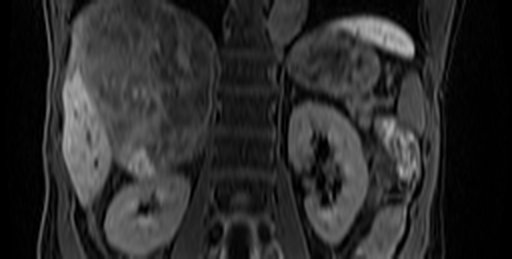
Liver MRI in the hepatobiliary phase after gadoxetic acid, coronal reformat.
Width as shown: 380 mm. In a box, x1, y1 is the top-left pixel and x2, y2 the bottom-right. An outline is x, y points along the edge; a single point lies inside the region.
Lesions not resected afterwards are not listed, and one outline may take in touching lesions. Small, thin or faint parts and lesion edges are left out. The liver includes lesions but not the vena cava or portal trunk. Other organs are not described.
{"liver": "box x1=62 y1=0 x2=217 y2=205 and outline 339,16 384,16 392,24 400,24 402,28 407,29 405,35 413,37 411,59 407,56 397,56 394,49 389,48 387,44 367,44 364,39 358,39 354,31 346,31 344,27 330,27 332,21 337,20", "spleen": "x1=398 y1=73 x2=425 y2=128", "lesion": "x1=78 y1=0 x2=217 y2=177; measuring 140 mm on this slice; hypointense to the surrounding liver"}